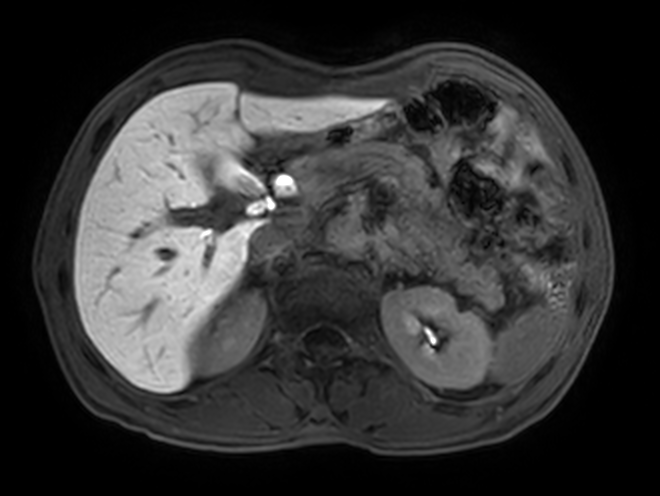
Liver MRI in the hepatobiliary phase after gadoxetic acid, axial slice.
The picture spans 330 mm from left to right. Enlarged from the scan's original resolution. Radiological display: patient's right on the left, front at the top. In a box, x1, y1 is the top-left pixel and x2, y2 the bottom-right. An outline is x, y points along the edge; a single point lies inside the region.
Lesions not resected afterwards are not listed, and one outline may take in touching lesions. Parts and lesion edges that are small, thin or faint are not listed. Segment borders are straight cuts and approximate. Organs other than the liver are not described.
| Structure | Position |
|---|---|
| Couinaud segment III | outline 244,94 290,100 335,96 379,100 381,105 365,115 315,131 252,131 240,115 240,98 |
| Couinaud segment IV | outline 208,82 235,86 235,117 243,126 245,145 196,171 130,118 164,92 |
| Couinaud segment V | outline 128,122 199,172 203,180 207,199 193,207 172,209 169,219 178,226 207,230 212,236 221,236 247,222 253,229 245,247 74,265 80,212 88,186 114,138 |
| Couinaud segment VI | outline 230,248 245,248 245,259 233,283 213,302 189,340 187,381 173,391 154,391 132,383 104,357 84,327 76,301 74,266 |